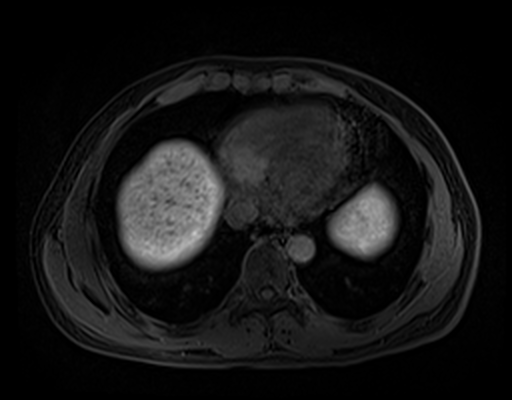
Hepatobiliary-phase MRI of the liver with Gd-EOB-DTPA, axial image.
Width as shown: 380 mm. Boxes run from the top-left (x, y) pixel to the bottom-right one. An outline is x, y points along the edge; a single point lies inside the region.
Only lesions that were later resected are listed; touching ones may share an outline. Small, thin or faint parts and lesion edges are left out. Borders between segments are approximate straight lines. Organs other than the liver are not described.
On this slice:
- Segment II: outline 372,190 381,194 389,206 393,224 391,235 377,251 356,253 342,247 334,239 332,224 348,204
- Segment IV: outline 170,142 185,142 205,158 221,190 221,197 217,203 202,197 185,183 148,161 148,156 158,146
- Segment VII: outline 204,224 209,224 209,233 201,245 191,255 167,265 146,265 136,259 128,247 128,244 155,240 172,232
- Segment VIII: outline 146,160 185,184 202,198 217,204 213,221 172,231 155,239 126,243 122,235 118,209 120,192 126,180
This slice passes through no resected lesion.